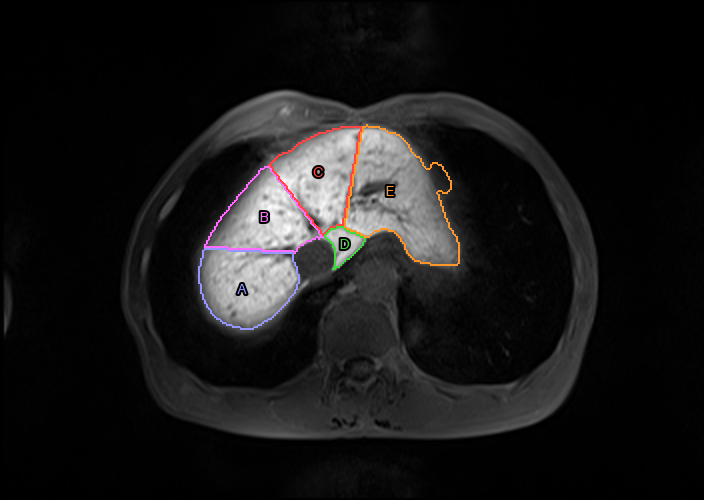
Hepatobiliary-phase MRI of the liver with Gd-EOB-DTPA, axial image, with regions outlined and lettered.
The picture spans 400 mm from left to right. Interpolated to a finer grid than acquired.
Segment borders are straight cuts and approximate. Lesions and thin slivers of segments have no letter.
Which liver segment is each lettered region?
A: segment VII (right posterior section, superior)
B: segment VIII (right anterior section, superior)
C: segment IV (left medial section)
D: segment I (caudate lobe)
E: segment II (left lateral section, superior)